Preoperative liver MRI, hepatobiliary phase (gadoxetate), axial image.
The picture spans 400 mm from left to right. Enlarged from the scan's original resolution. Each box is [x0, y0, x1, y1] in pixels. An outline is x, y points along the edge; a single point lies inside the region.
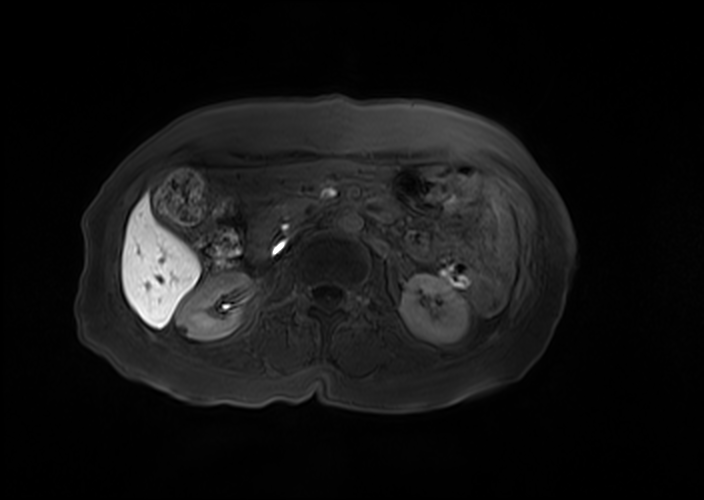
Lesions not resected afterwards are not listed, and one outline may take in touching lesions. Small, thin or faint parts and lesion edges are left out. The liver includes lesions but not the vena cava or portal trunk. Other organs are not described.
Anatomy and findings:
- Liver: [122, 192, 199, 327]
- Right back muscle group (paraspinal): (289, 351)
- Left back muscle group (paraspinal): (360, 352)